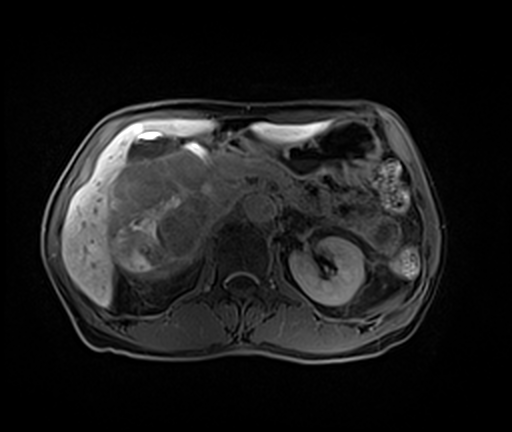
Gadoxetic acid (Gd-EOB-DTPA) enhanced liver MRI, hepatobiliary phase, transverse slice.
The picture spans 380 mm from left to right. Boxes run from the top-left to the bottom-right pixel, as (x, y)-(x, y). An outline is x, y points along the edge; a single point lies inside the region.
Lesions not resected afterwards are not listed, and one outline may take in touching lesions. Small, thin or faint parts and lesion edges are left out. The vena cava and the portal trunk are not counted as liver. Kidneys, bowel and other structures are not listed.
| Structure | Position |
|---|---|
| liver | (64, 118)-(221, 307) and (250, 120)-(331, 143) |
| right paraspinal muscle group | (128, 300)-(237, 347) |
| left paraspinal muscle group | (246, 302)-(359, 351) |
| focal liver lesion | (108, 150)-(221, 275); longest diameter 101 mm here; hypointense to the surrounding liver |